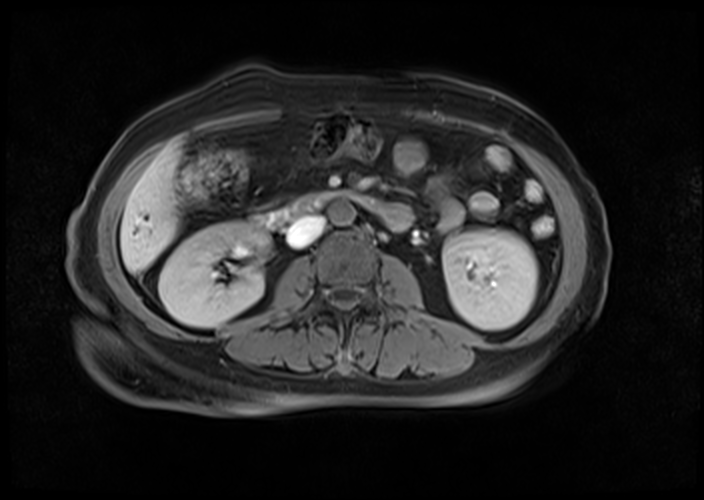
Gadoxetic acid (Gd-EOB-DTPA) enhanced liver MRI, hepatobiliary phase, transverse slice.
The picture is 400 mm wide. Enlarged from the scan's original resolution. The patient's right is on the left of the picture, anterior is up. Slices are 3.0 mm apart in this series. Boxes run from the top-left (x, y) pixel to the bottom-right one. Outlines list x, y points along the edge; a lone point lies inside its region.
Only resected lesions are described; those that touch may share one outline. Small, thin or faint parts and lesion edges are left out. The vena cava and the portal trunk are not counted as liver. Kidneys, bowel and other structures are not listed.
Anatomy and findings:
- Liver: outline 176,136 185,136 173,174 179,231 147,267 141,271 128,271 120,247 124,208 148,166
- Right paraspinal musculature: outline 308,328 327,328 335,336 335,349 323,356 329,360 323,367 294,371 285,365 246,363 234,359 226,351 228,342 238,336 282,330 297,332
- Left paraspinal musculature: outline 362,326 382,332 398,326 421,328 459,344 471,357 465,367 447,373 420,375 404,369 395,377 378,377 373,367 362,369 358,360 364,356 352,351 354,334
This slice passes through no resected lesion.